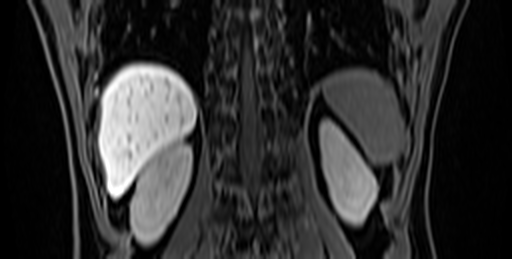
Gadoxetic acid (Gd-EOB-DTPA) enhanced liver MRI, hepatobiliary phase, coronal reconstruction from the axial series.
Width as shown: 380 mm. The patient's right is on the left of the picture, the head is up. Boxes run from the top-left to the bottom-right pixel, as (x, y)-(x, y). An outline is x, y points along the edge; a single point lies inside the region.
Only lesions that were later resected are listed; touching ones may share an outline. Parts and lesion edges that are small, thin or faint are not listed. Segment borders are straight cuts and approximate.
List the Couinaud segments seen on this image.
Segments 6 and 7.
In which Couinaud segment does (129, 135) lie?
Segment 6.
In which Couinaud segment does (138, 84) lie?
Segment 7.